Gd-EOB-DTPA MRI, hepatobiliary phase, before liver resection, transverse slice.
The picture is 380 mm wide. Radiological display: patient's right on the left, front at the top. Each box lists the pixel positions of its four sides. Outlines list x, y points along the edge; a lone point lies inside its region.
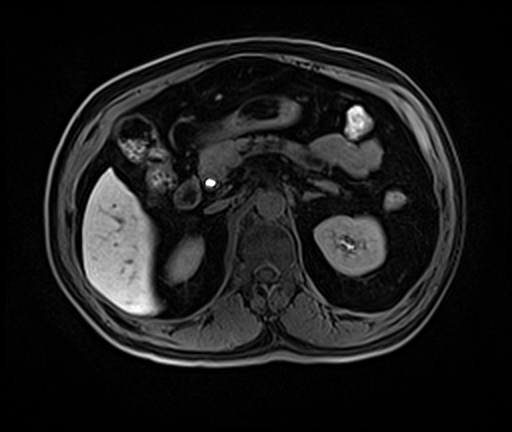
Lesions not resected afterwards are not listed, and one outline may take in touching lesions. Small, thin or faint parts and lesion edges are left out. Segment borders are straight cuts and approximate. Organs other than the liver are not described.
Segment V is seen at outline (106, 170) (111, 170) (111, 173) (137, 198) (141, 211) (151, 220) (155, 235) (151, 242) (151, 251) (84, 263) (80, 255) (84, 210) (96, 180). Segment VI occupies outline (144, 252) (151, 252) (153, 256) (153, 301) (159, 314) (155, 317) (142, 317) (130, 313) (108, 301) (90, 281) (84, 267) (84, 264) (90, 262).
No resected lesion lies on this slice.